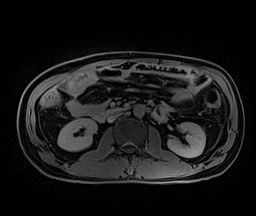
Gd-EOB-DTPA MRI, hepatobiliary phase, before liver resection, axial image.
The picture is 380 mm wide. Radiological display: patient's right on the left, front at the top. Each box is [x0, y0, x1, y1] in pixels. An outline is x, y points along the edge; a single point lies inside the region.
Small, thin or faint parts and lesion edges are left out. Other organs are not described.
{"right back muscle group (paraspinal)": "outline 111,158 121,158 126,161 127,168 124,172 124,174 126,176 125,177 98,177 77,173 72,171 71,169 71,165 77,162 105,162 106,160", "left back muscle group (paraspinal)": "outline 137,158 142,161 145,159 150,159 154,162 184,162 190,166 190,170 176,175 151,178 145,178 142,176 138,177 136,175 137,172 132,169 132,162"}